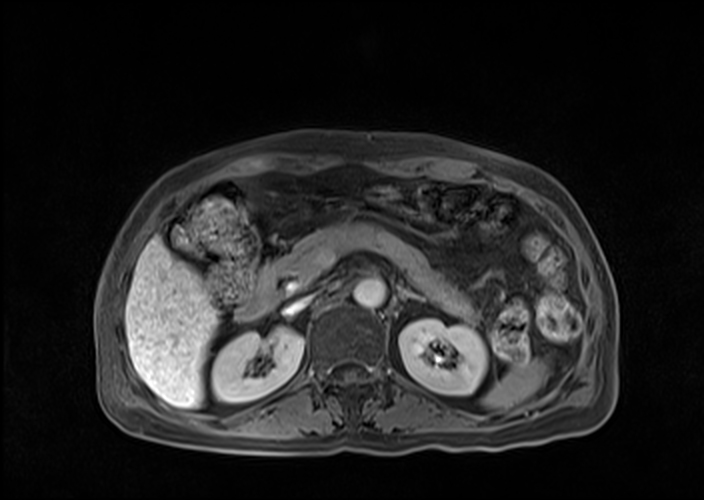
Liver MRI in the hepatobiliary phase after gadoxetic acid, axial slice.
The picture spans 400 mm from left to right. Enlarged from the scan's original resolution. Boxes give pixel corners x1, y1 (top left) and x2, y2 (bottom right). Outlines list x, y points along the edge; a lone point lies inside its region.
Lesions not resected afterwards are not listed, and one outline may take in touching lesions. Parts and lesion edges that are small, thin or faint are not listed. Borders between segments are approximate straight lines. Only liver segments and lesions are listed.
Segment V: (164, 291). Segment VI lies at (168, 358).
No resected lesion lies on this slice.